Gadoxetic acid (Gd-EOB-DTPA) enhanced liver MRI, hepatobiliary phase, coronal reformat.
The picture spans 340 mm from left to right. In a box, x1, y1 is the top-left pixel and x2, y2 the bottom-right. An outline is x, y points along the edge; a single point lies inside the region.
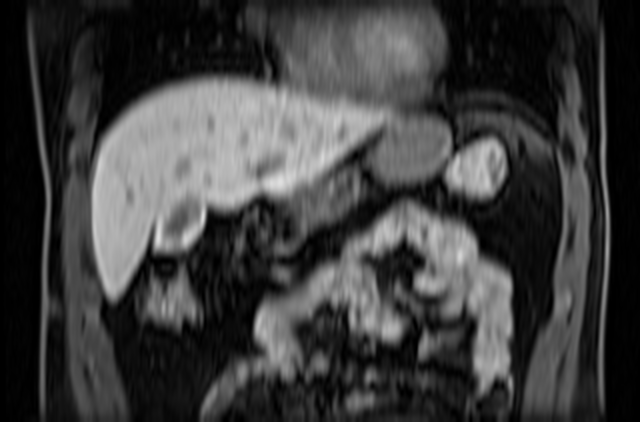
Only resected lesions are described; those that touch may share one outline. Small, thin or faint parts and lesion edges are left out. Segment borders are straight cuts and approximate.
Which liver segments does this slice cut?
Couinaud segments II, III, IV, V and VIII.
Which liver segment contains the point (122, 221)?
Couinaud segment V.
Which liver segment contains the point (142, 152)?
Couinaud segment VIII.
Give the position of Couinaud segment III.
x1=264 y1=171 x2=317 y2=190.